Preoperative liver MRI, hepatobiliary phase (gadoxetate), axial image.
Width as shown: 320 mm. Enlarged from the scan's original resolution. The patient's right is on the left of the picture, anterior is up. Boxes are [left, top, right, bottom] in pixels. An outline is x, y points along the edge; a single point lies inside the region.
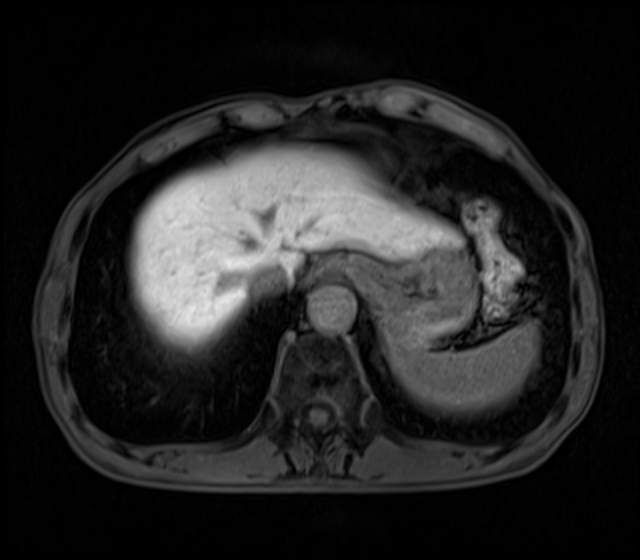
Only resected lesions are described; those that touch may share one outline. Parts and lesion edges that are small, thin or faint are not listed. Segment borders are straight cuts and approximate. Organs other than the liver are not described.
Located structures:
- Segment I: outline 278,248 295,248 303,252 301,263 291,275 288,275 279,265 268,263 268,256
- Segment II: outline 270,150 337,154 451,224 461,232 463,245 459,249 430,249 407,261 384,261 355,247 330,247 323,251 276,247
- Segment IV: outline 258,152 267,152 271,176 271,223 277,249 267,257 156,199 164,188 188,174 219,168
- Segment VII: outline 236,280 247,282 241,307 231,319 195,343 164,335 142,303 142,298 148,296
- Segment VIII: outline 154,200 255,250 267,258 269,265 245,279 140,297 134,263 136,230 142,214